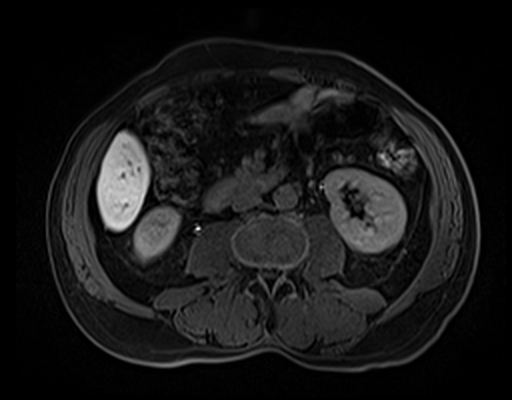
Hepatobiliary-phase MRI of the liver with Gd-EOB-DTPA, transverse slice.
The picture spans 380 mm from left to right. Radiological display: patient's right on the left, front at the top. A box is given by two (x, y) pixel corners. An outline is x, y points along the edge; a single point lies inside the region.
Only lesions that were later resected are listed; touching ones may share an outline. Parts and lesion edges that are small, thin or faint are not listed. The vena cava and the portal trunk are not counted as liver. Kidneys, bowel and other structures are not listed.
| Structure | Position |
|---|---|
| liver | (98, 132)-(147, 229) |
| right back muscle group (paraspinal) | (174, 288)-(259, 345) |
| left back muscle group (paraspinal) | (276, 292)-(367, 347) |
This slice passes through no resected lesion.